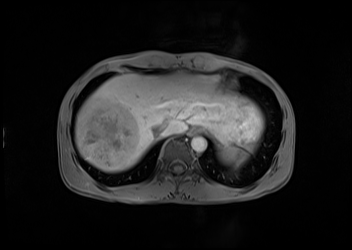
Preoperative liver MRI, hepatobiliary phase (gadoxetate): 7 axial slices through the liver, ordered from head to feet.
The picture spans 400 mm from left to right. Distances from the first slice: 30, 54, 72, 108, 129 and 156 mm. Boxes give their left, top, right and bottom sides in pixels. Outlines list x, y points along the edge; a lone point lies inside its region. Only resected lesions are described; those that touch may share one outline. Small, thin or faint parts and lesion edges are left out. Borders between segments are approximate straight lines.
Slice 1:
Seen here: segments I, II, IV, VII and VIII. Liver lesion at left=81, top=102, right=138, bottom=161, located in segment VII, measuring 71 mm on this slice.
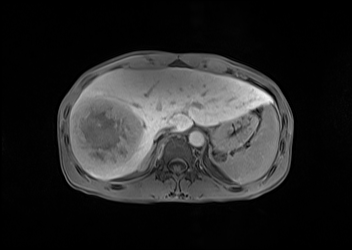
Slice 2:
Seen here: segments I, II, IV, VII and VIII. Liver lesion at left=70, top=97, right=143, bottom=166, lying in segment VII, longest diameter 85 mm here, hypointense to the surrounding liver.
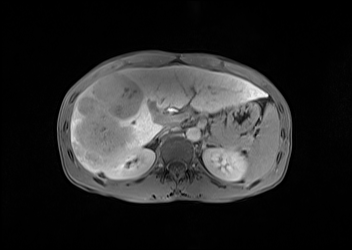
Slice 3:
Seen here: segments III, IV, V and VI. Liver lesion at left=72, top=72, right=143, bottom=162, in segment VI, partly also segment V, measuring 110 mm on this slice, darker than the surrounding parenchyma.
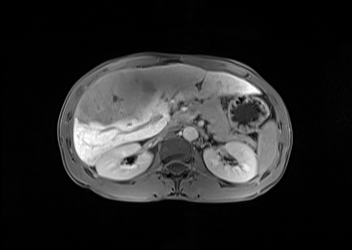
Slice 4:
Seen here: segments III, IV, V and VI. Liver lesion at left=74, top=70, right=156, bottom=123, lying in segments IV, V and VI, measuring 99 mm on this slice, hypointense relative to the liver.
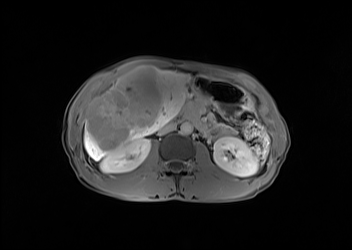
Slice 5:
Seen here: segments IV, V and VI. Liver lesion at left=86, top=68, right=163, bottom=151, located in segments IV, V and VI, longest diameter 110 mm here, hypointense relative to the liver.
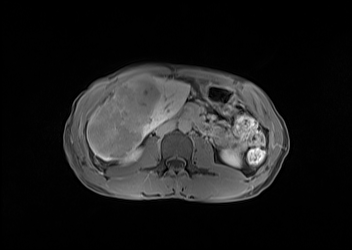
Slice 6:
Seen here: segments IV, V and VI. Liver lesion at left=87, top=76, right=161, bottom=157, lying in segments IV, V and VI, measuring 103 mm on this slice.
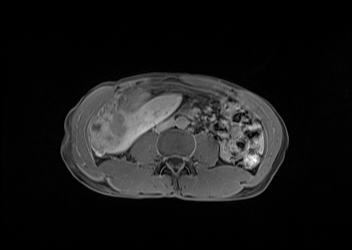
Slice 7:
Seen here: segments IV, V and VI. Liver lesion at left=91, top=98, right=137, bottom=154, lying in segment VI, partly also segment V, measuring 78 mm on this slice.
Summary: liver lesion in segments V, VI and VII, up to 116 mm across; later resected.